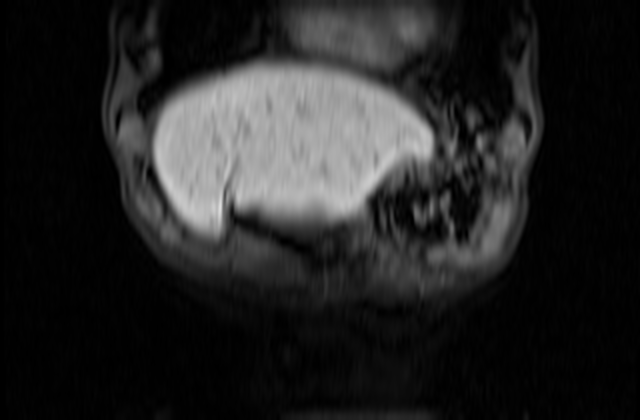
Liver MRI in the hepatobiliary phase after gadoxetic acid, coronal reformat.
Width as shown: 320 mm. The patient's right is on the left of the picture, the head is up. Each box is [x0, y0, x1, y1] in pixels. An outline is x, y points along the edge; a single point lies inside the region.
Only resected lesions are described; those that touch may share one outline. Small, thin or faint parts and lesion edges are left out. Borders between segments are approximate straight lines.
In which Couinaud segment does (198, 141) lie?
Couinaud segment IV.
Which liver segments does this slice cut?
Couinaud segments II, III and IV.